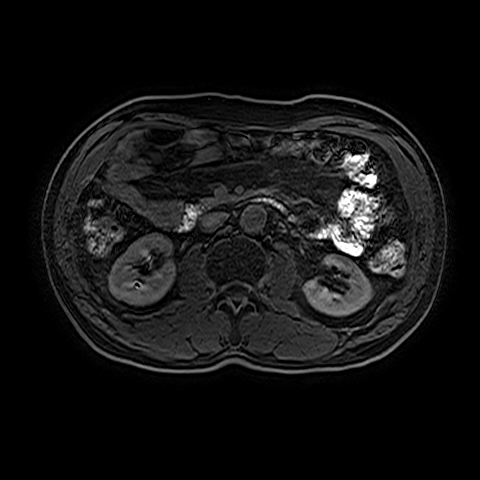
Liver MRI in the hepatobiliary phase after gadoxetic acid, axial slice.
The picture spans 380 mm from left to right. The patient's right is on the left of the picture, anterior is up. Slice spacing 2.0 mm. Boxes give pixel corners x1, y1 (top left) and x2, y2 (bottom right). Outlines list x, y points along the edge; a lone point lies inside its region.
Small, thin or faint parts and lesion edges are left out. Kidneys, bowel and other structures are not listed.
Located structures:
- Right paraspinal musculature: x1=129 y1=306 x2=231 y2=358
- Left paraspinal musculature: x1=239 y1=312 x2=337 y2=360